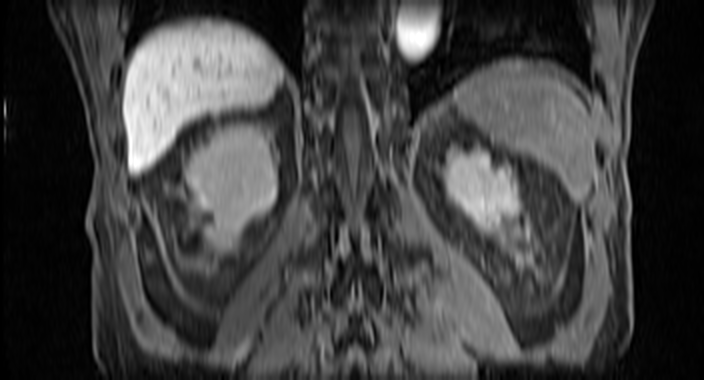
Gd-EOB-DTPA MRI, hepatobiliary phase, before liver resection, coronal reconstruction from the axial series.
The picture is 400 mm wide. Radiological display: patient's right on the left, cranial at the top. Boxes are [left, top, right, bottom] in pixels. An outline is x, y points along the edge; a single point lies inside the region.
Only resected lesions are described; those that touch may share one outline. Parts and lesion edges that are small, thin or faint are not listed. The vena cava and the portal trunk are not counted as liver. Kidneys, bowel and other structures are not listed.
{"liver": "outline 189,16 218,16 221,21 246,26 279,59 279,83 275,93 267,96 266,105 250,105 248,110 207,110 201,120 187,120 175,133 173,146 156,163 144,173 131,173 128,133 122,125 126,64 155,26 186,21", "spleen": "outline 499,63 541,69 566,84 569,93 581,101 579,109 587,133 583,178 570,178 530,152 505,147 476,120 466,120 460,114 456,104 460,85 467,79 482,79"}
No resected lesion lies on this slice.